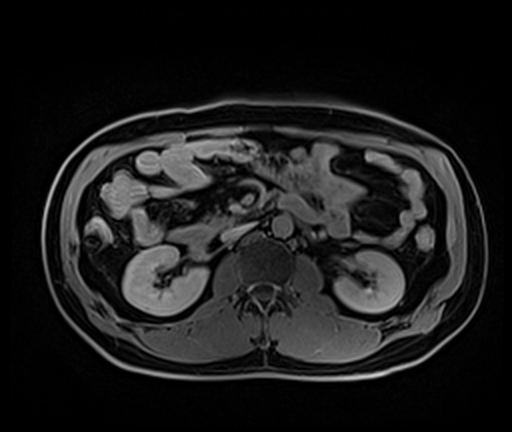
Gd-EOB-DTPA MRI, hepatobiliary phase, before liver resection, transverse slice.
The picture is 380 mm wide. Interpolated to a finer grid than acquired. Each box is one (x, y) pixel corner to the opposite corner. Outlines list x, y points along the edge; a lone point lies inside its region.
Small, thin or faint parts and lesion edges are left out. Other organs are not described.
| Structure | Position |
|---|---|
| right paraspinal muscle group | outline 224,312 231,312 238,318 257,316 261,320 259,337 252,337 249,343 253,347 241,355 222,357 219,361 178,361 156,351 144,337 150,330 163,332 174,328 193,328 |
| left paraspinal muscle group | outline 298,306 336,322 377,328 379,341 371,351 351,361 302,361 282,355 276,351 278,342 270,337 268,322 274,312 281,312 289,318 |